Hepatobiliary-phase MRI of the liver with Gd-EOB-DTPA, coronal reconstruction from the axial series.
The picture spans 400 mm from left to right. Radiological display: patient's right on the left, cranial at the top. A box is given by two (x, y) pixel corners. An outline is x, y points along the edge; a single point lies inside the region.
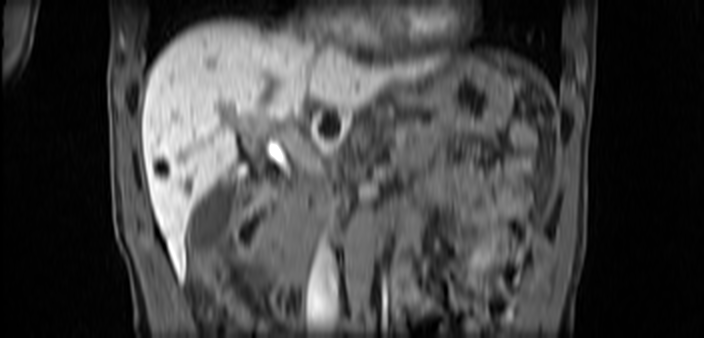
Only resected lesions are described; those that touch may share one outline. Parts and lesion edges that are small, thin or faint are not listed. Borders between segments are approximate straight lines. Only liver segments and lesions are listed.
Couinaud segment I lies at (329, 128). Couinaud segment II lies at (340, 83). Couinaud segment IV lies at (293, 87). Couinaud segment V is seen at (184, 155). Couinaud segment VIII lies at (226, 67).